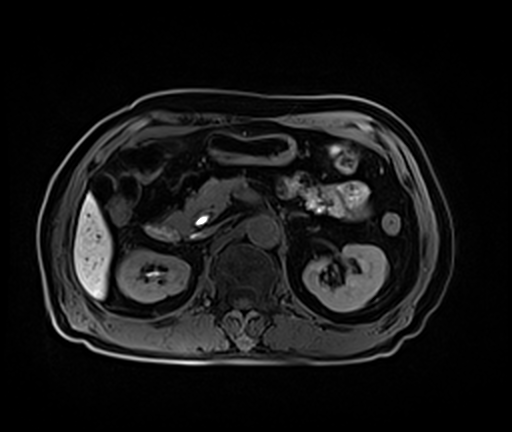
Hepatobiliary-phase MRI of the liver with Gd-EOB-DTPA, axial image.
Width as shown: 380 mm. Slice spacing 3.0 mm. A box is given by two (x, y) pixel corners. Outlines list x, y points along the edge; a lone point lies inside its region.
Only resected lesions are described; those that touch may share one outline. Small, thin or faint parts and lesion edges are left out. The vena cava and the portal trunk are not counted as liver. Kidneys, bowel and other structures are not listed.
Anatomy and findings:
- Liver: outline (88, 194) (97, 204) (111, 246) (105, 272) (105, 293) (101, 297) (94, 297) (82, 285) (74, 263) (78, 218)
- Right back muscle group (paraspinal): outline (200, 312) (206, 316) (213, 316) (220, 326) (226, 322) (239, 324) (239, 335) (237, 339) (229, 342) (229, 349) (197, 353) (134, 349) (112, 343) (104, 331) (104, 324) (108, 320) (132, 326) (167, 328) (185, 322) (190, 316)
- Left back muscle group (paraspinal): outline (276, 314) (295, 316) (316, 328) (323, 328) (324, 330) (367, 334) (367, 339) (361, 345) (349, 351) (272, 349) (269, 345) (266, 345) (265, 341) (252, 337) (248, 333) (248, 328) (252, 322) (267, 320)